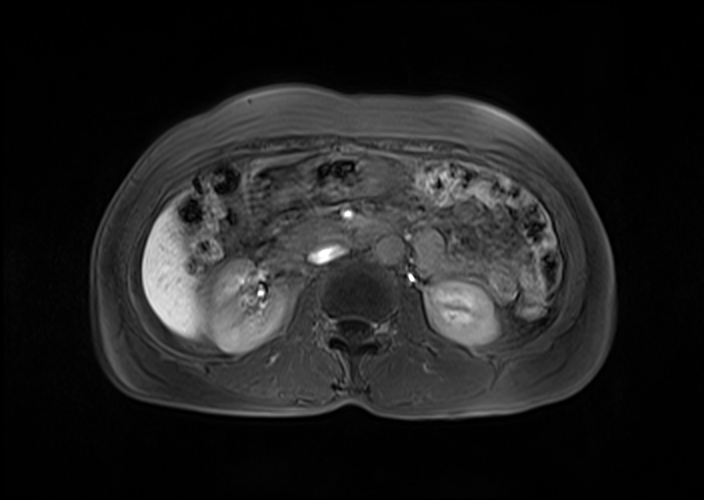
Liver MRI in the hepatobiliary phase after gadoxetic acid, axial image.
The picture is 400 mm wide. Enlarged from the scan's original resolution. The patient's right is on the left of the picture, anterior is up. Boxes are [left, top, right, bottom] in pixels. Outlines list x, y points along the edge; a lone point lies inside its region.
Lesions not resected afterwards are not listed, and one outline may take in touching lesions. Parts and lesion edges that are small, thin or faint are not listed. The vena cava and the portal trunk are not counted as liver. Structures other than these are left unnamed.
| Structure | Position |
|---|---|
| liver | [144, 210, 197, 335] |
| right paraspinal muscle group | (299, 370) |
| left paraspinal muscle group | (407, 374) |
No lesion that was later resected is cut by this slice.